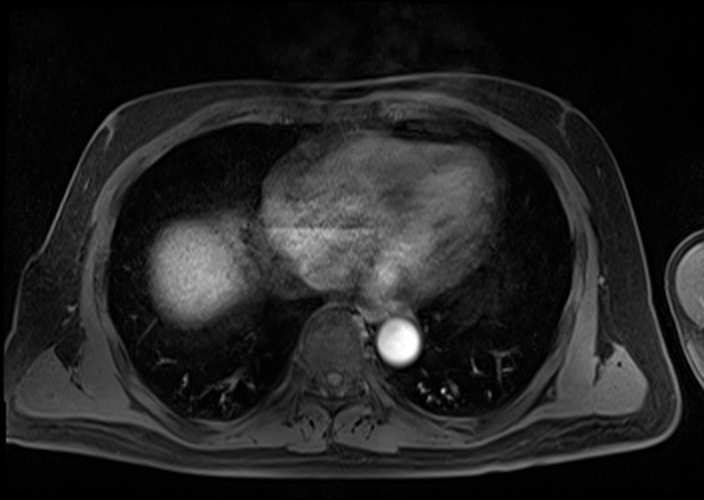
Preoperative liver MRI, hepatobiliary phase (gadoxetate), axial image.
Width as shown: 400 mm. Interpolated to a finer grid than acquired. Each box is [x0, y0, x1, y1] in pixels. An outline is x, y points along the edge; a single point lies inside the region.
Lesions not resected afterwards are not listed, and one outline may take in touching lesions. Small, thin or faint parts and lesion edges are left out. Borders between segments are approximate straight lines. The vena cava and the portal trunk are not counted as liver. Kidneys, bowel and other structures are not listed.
The liver lies at [152, 226, 243, 325].
No lesion that was later resected is cut by this slice.